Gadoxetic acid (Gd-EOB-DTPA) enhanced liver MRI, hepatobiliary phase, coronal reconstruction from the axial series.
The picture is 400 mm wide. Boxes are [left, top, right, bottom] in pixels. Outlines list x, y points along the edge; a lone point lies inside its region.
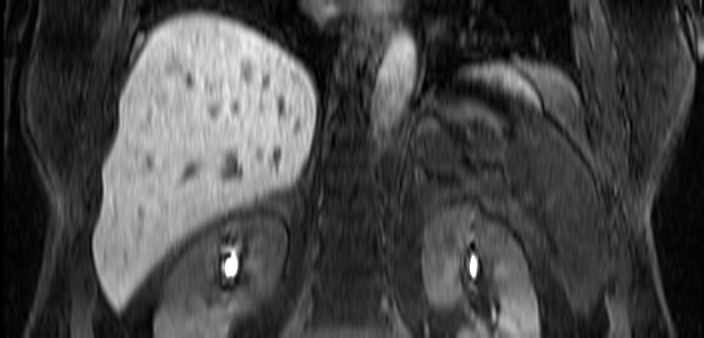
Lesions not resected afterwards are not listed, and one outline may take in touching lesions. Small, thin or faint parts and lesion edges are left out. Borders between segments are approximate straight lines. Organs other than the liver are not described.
Segment V occupies outline 111,153 201,154 193,159 193,167 199,170 199,178 189,186 193,199 183,207 193,212 189,231 147,270 118,316 108,304 94,257 94,233 104,199 102,170. Segment VI lies at outline 203,153 308,153 309,157 297,188 289,194 271,194 268,200 251,200 248,205 223,210 220,216 208,216 190,231 194,212 184,207 194,199 190,186 200,178 194,159. Segment VII lies at outline 187,16 220,16 241,32 270,42 305,70 315,101 310,153 201,153 212,138 200,131 130,125 138,117 124,112 146,104 138,91 150,77 134,70 150,67 142,59 160,27. Segment VIII occupies outline 131,74 149,75 145,88 137,91 145,104 123,112 125,116 137,117 129,122 131,127 178,127 181,132 200,132 211,141 206,142 199,152 112,152 120,120 120,91.
This slice passes through no resected lesion.